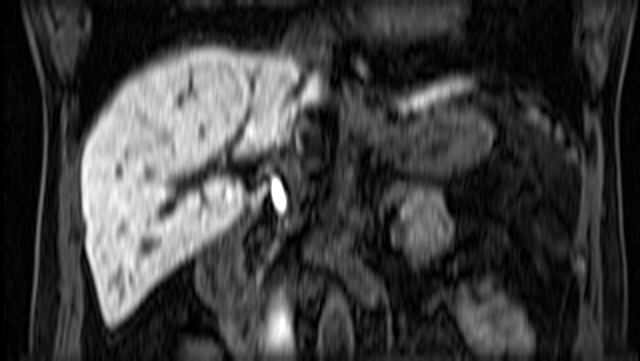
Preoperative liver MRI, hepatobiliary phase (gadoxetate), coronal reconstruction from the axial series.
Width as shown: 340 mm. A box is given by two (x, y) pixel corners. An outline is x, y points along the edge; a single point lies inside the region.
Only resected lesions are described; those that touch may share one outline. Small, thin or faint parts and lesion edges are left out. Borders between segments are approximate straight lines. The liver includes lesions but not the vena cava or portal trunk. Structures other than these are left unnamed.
The liver lies at outline (167, 51) (284, 56) (293, 63) (297, 90) (306, 88) (307, 73) (316, 73) (317, 100) (306, 101) (295, 114) (297, 130) (301, 118) (309, 119) (301, 142) (307, 150) (287, 151) (286, 140) (275, 140) (256, 157) (213, 157) (219, 175) (239, 176) (243, 212) (157, 281) (126, 321) (107, 326) (86, 252) (80, 184) (84, 136) (122, 74) and outline (443, 79) (472, 79) (473, 83) (467, 84) (461, 94) (455, 95) (452, 101) (436, 101) (428, 112) (400, 111) (398, 102) (404, 100) (409, 90) (424, 90) (427, 85) (440, 85).
No lesion that was later resected is cut by this slice.